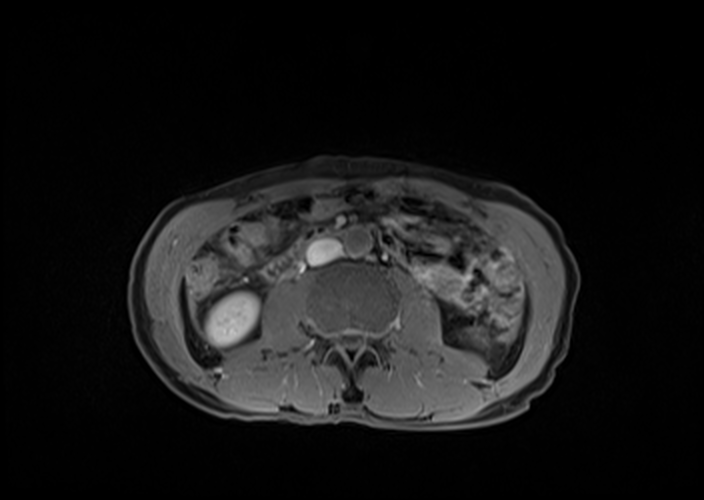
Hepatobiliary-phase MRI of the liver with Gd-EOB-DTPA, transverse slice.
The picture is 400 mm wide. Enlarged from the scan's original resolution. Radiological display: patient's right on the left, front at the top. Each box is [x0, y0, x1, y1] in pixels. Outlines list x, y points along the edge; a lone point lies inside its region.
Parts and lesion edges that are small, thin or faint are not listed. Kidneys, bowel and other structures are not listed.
The right back muscle group (paraspinal) occupies [218, 362, 343, 413]. The left back muscle group (paraspinal) lies at [360, 354, 479, 415].